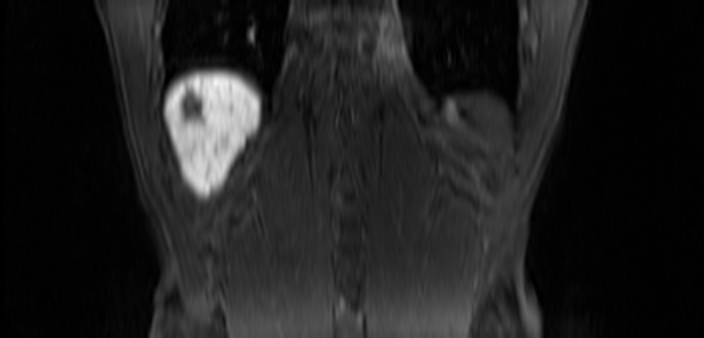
Gd-EOB-DTPA MRI, hepatobiliary phase, before liver resection, coronal reformatted image.
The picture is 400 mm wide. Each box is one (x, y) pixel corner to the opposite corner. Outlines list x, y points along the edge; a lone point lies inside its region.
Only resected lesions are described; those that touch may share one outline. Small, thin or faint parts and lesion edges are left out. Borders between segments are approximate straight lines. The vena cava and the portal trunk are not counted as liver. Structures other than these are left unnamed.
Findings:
- Liver: outline 185,74 246,74 251,83 257,85 255,93 259,96 261,120 257,122 257,130 247,138 245,151 231,159 223,188 209,189 206,200 199,200 200,191 191,189 190,180 184,178 180,154 176,143 170,141 164,114 172,80 182,79
- Spleen: outline 465,100 496,100 495,109 503,117 505,128 503,135 499,136 496,131 485,131 480,125 478,117 472,114 476,107 474,105 465,105
- Lesion: outline 187,90 192,90 195,95 200,95 203,101 203,114 201,117 200,126 180,125 182,120 180,114 180,101; lying in segment VII; 22 mm across on this slice; hypointense to the surrounding liver